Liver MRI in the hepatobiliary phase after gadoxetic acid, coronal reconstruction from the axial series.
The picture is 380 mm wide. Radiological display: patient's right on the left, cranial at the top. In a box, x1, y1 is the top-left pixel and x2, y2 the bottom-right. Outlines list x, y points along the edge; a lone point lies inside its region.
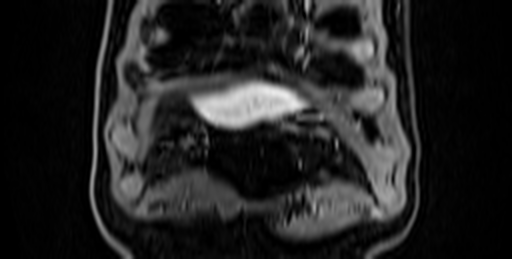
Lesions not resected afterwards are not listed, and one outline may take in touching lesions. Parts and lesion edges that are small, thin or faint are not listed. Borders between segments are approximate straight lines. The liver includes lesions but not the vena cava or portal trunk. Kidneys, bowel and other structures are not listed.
The liver is seen at outline 255,81 286,89 301,102 299,108 291,108 289,112 281,112 279,116 261,116 259,120 251,120 249,124 216,124 214,120 204,116 194,104 199,97 212,97 215,93 226,93 229,89 238,89 241,85 252,85.
No resected lesion lies on this slice.